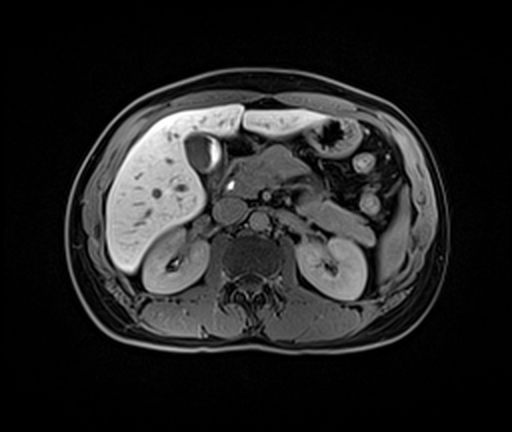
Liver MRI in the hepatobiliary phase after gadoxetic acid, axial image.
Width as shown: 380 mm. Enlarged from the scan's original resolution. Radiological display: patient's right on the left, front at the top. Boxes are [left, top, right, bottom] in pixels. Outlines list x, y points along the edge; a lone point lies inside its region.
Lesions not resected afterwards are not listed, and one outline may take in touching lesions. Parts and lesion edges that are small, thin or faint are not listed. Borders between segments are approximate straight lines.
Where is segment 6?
Outline 114,184 126,188 193,196 201,198 203,205 189,219 164,229 154,237 135,269 126,271 114,263 106,237 106,204.
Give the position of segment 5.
Outline 180,112 193,128 183,140 183,149 189,165 199,178 203,199 173,191 140,189 114,183 132,146 156,122.
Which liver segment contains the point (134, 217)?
Segment 6.
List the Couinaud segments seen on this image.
Segments 3, 4, 5 and 6.